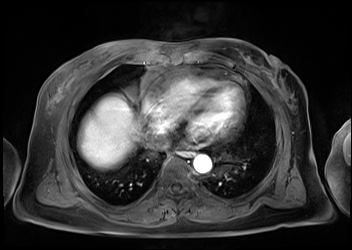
Hepatobiliary-phase MRI of the liver with Gd-EOB-DTPA, transverse slice.
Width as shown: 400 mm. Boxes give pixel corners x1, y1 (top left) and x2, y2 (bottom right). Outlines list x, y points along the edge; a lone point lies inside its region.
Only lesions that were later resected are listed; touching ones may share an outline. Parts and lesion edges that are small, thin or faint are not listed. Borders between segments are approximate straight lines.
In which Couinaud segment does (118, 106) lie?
Segment 4.
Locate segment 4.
Outline 107,97 117,97 129,106 140,123 142,135 102,101.
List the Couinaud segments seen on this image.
Segments 4, 7 and 8.
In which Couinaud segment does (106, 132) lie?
Segment 8.
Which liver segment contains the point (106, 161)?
Segment 7.